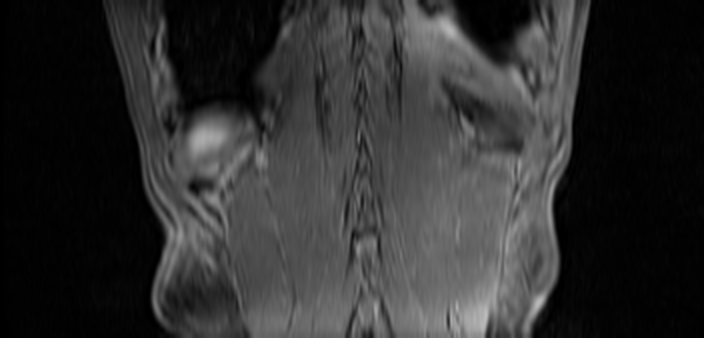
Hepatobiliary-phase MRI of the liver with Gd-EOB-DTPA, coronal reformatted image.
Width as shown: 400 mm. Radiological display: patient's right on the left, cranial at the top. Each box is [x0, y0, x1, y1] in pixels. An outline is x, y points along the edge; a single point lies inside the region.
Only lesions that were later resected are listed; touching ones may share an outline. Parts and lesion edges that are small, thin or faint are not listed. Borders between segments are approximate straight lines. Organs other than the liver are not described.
Findings:
- Segment VI: (199, 139)
- Segment VII: (211, 121)
This slice passes through no resected lesion.